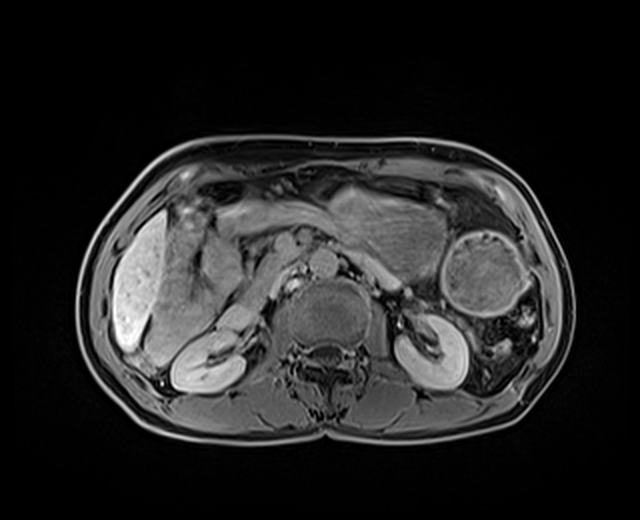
Gadoxetic acid (Gd-EOB-DTPA) enhanced liver MRI, hepatobiliary phase, axial image.
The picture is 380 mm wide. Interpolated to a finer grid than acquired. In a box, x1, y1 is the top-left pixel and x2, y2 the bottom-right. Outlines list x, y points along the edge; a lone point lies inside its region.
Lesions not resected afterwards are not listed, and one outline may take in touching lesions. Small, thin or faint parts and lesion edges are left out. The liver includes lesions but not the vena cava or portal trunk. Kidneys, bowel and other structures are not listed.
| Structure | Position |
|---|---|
| liver | x1=112 y1=210 x2=167 y2=353 |
| right paraspinal muscle group | x1=172 y1=378 x2=321 y2=429 |
| left paraspinal muscle group | x1=334 y1=376 x2=477 y2=431 |
No lesion that was later resected is cut by this slice.